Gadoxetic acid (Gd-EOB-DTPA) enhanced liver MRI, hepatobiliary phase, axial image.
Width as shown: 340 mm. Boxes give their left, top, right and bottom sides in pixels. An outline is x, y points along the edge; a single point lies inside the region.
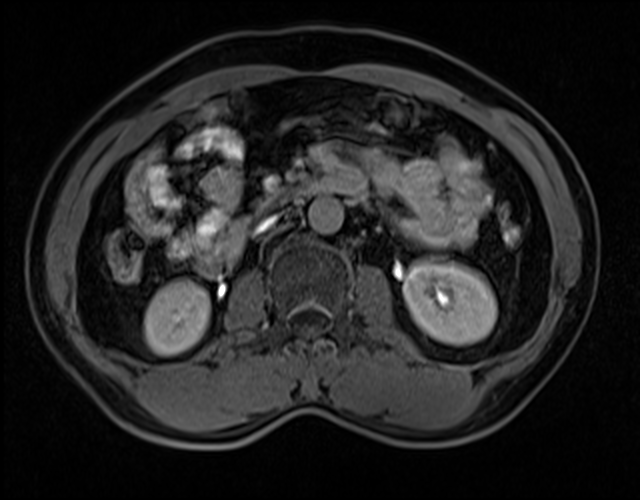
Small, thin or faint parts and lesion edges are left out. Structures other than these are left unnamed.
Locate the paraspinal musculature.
Right paraspinal musculature: left=142, top=356, right=307, bottom=429. The left paraspinal musculature occupies left=318, top=348, right=473, bottom=427.